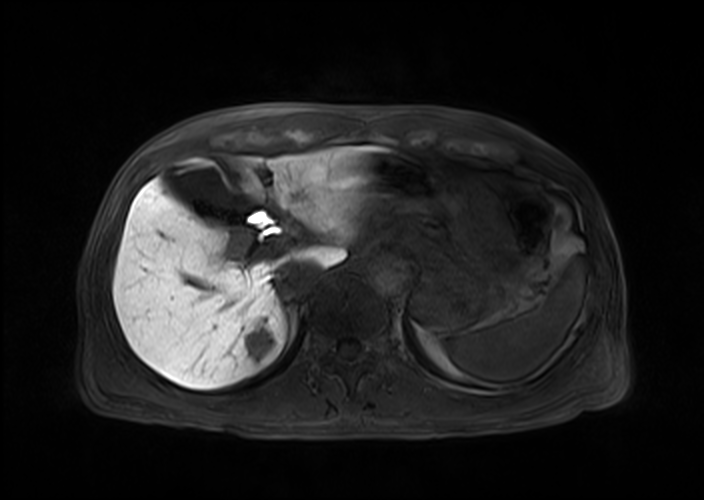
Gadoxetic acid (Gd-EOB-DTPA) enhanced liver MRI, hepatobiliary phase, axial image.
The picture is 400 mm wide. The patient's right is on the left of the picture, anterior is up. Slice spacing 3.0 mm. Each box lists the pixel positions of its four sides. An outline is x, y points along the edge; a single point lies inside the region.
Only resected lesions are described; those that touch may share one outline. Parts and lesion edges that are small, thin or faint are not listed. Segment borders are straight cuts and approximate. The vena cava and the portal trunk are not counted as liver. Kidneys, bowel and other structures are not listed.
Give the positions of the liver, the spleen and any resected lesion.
The liver occupies outline (152, 180) (157, 180) (168, 196) (183, 204) (187, 213) (204, 228) (235, 234) (264, 262) (273, 266) (273, 289) (285, 318) (287, 339) (283, 349) (251, 377) (217, 389) (182, 387) (146, 363) (128, 343) (114, 303) (114, 268) (132, 200) and outline (346, 146) (383, 148) (370, 151) (359, 160) (367, 197) (357, 216) (357, 235) (351, 243) (336, 243) (325, 233) (312, 231) (280, 207) (274, 197) (274, 176) (267, 165) (257, 170) (263, 199) (248, 199) (244, 195) (238, 156) (255, 156) (269, 162) (282, 156) and outline (318, 244) (343, 248) (347, 252) (347, 257) (329, 267) (324, 267) (315, 259) (296, 259) (294, 257) (294, 250) (306, 246) (317, 246). The spleen occupies outline (574, 264) (583, 270) (581, 299) (565, 335) (549, 353) (515, 375) (492, 375) (456, 361) (452, 346) (458, 338) (533, 314) (568, 279).